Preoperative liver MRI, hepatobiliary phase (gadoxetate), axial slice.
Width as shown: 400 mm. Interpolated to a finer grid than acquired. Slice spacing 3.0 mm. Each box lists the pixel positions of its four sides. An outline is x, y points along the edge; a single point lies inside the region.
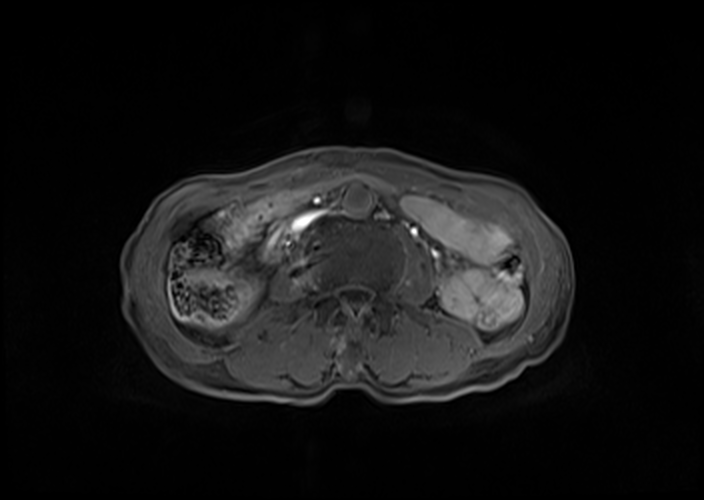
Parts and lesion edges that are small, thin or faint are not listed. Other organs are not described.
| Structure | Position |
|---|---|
| right paraspinal muscle group (erector spinae) | left=228, top=324, right=335, bottom=389 |
| left paraspinal muscle group (erector spinae) | left=368, top=320, right=471, bottom=385 |